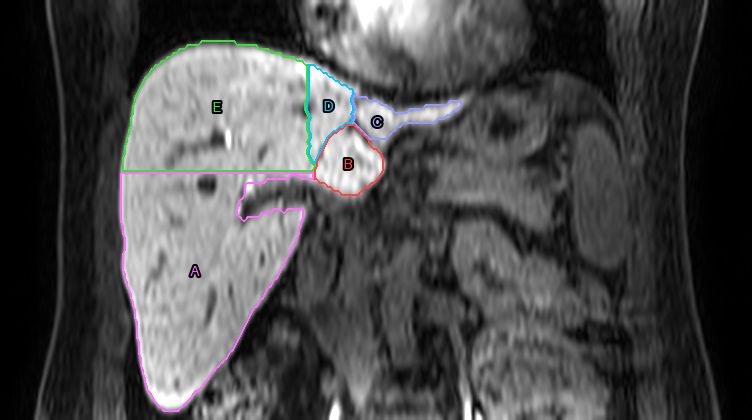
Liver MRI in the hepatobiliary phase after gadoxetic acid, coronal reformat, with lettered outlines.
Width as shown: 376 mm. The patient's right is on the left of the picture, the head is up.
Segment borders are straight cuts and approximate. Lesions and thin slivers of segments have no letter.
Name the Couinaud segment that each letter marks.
A: Couinaud segment V
B: Couinaud segment I
C: Couinaud segment II
D: Couinaud segment IV
E: Couinaud segment VIII